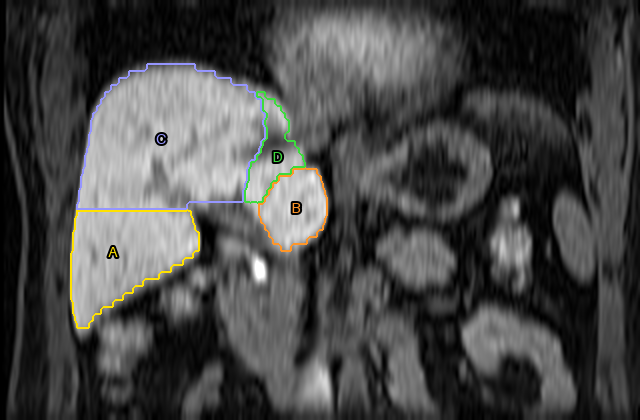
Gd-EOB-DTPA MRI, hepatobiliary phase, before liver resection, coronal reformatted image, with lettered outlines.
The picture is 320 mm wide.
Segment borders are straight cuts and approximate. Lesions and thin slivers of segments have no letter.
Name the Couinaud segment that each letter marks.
A: segment V
B: segment I
C: segment VIII
D: segment IV